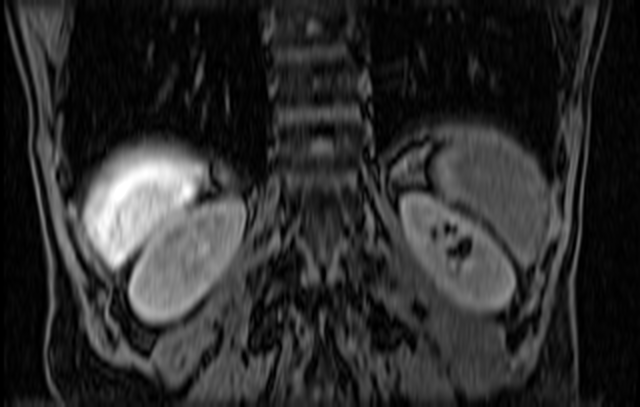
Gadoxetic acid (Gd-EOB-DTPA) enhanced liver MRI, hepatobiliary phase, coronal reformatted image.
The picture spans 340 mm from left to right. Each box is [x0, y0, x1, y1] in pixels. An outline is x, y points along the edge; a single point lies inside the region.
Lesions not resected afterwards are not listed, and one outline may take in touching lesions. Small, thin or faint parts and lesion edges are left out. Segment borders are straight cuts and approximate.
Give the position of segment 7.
[118, 147, 197, 169].
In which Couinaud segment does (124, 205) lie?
Segment 6.
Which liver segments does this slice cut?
Segments 6 and 7.